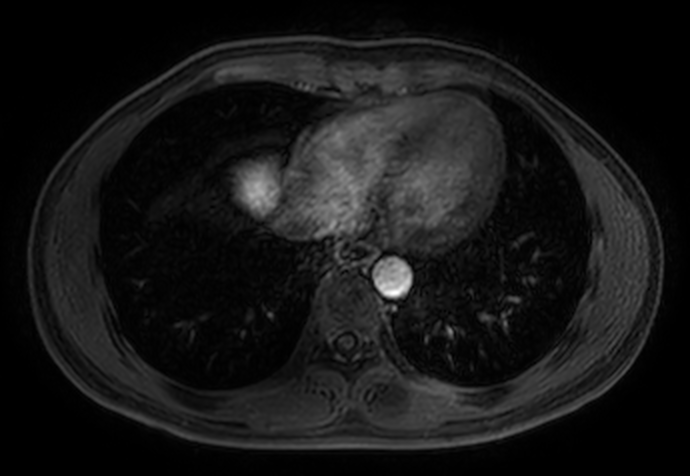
Preoperative liver MRI, hepatobiliary phase (gadoxetate), axial image.
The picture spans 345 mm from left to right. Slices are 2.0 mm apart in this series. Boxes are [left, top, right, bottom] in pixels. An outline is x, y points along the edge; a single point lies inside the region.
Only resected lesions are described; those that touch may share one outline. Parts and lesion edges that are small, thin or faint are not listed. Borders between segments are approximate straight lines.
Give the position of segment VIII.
(255, 192).
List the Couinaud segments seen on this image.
Segment VIII.